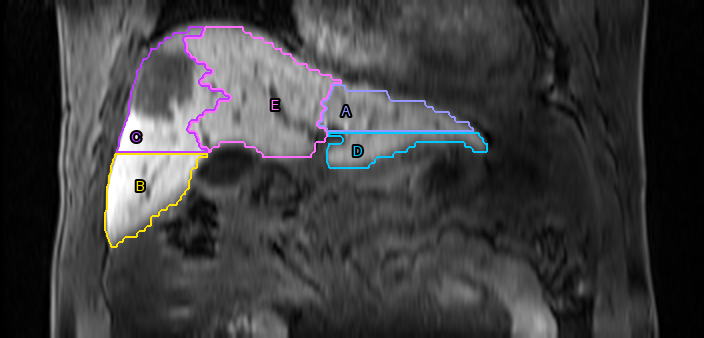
Hepatobiliary-phase MRI of the liver with Gd-EOB-DTPA, coronal reconstruction from the axial series, with regions outlined and lettered.
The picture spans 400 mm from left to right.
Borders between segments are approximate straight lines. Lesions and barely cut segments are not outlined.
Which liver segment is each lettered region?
A: Couinaud segment II
B: Couinaud segment V
C: Couinaud segment VIII
D: Couinaud segment III
E: Couinaud segment IV